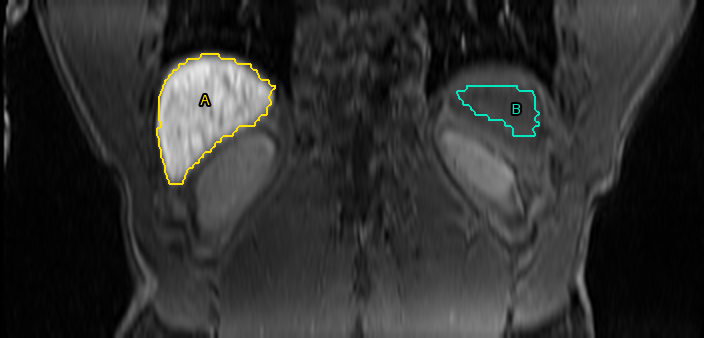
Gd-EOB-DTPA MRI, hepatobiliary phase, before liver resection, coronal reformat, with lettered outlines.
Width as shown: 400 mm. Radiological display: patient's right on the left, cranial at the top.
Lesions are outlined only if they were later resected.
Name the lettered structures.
A: liver
B: spleen